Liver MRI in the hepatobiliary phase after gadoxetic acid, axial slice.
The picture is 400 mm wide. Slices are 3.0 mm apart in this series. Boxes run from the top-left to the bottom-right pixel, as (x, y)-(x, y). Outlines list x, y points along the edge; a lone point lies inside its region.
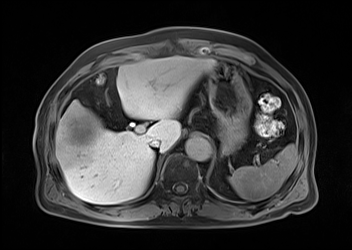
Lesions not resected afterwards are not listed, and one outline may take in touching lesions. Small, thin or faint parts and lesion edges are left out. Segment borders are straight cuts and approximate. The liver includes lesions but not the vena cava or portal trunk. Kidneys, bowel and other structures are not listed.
{"liver": "outline (172, 56) (214, 59) (216, 63) (199, 77) (172, 118) (180, 124) (177, 140) (163, 152) (160, 152) (159, 139) (147, 142) (155, 158) (143, 192) (117, 204) (92, 203) (74, 194) (67, 186) (55, 153) (57, 125) (67, 107) (77, 99) (105, 129) (144, 135) (158, 120) (136, 119) (122, 108) (116, 84) (118, 68) (144, 59)", "spleen": "outline (290, 144) (294, 145) (296, 148) (295, 162) (291, 170) (285, 176) (282, 185) (276, 192) (264, 198) (250, 200) (241, 195) (233, 187) (231, 178) (235, 170) (245, 166) (253, 166) (256, 168) (263, 167) (275, 159) (277, 155)", "hepatic lesion": "outline (80, 110) (83, 110) (92, 118) (97, 129) (93, 143) (83, 149) (73, 149) (64, 142) (60, 131) (64, 119); lying in segment V; measuring 47 mm on this slice; hypointense relative to the liver"}